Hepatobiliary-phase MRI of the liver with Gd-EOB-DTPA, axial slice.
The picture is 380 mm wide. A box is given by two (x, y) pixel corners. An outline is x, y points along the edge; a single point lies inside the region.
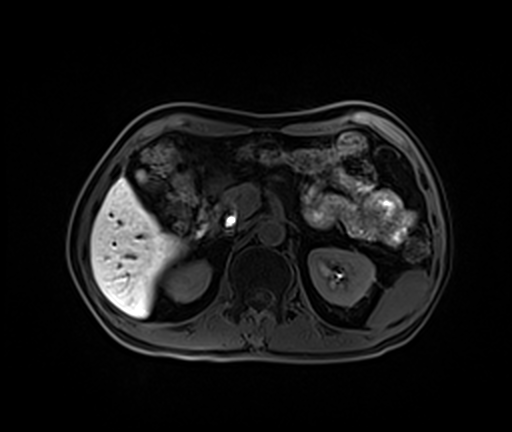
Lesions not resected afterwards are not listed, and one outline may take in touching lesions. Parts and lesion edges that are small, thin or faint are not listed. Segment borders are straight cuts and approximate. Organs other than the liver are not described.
Segment V lies at (121, 221). Segment VI: (126, 274).
This slice passes through no resected lesion.